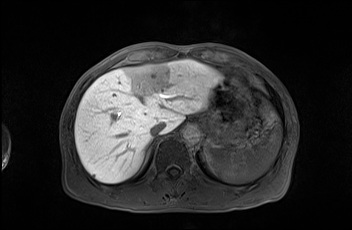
Liver MRI in the hepatobiliary phase after gadoxetic acid, axial slice.
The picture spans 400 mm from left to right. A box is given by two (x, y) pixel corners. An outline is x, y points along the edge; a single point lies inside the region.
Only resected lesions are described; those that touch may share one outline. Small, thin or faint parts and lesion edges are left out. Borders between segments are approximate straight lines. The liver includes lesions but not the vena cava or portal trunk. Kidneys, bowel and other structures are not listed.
{"liver": "(74, 59)-(222, 183)", "spleen": "outline (276, 128) (282, 132) (277, 150) (274, 152) (269, 165) (253, 178) (244, 179) (243, 181) (225, 179) (211, 164) (208, 157) (210, 151) (218, 150) (223, 153) (241, 154) (250, 149) (254, 144) (262, 141)"}
No resected lesion lies on this slice.